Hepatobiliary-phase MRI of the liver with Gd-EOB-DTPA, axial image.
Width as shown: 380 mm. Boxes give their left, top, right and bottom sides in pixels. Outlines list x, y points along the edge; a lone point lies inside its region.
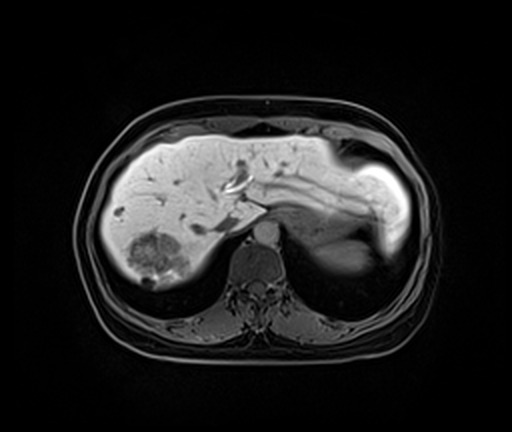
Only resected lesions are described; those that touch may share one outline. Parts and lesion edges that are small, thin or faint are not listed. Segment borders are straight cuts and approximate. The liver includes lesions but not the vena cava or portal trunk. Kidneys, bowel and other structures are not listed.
{"liver": "outline (206, 134) (230, 138) (311, 136) (327, 144) (331, 157) (344, 170) (357, 172) (379, 166) (395, 178) (407, 198) (405, 229) (388, 249) (382, 218) (373, 209) (328, 213) (297, 201) (274, 201) (243, 227) (226, 215) (215, 226) (217, 243) (197, 271) (187, 279) (146, 289) (118, 267) (102, 237) (102, 216) (114, 184) (136, 158) (154, 146)", "spleen": "left=318, top=244, right=365, bottom=269", "hepatic lesion": "left=126, top=232, right=191, bottom=289; in segment 7; longest diameter 52 mm here; hypointense relative to the liver"}